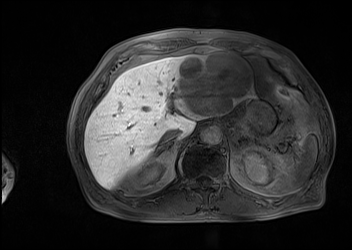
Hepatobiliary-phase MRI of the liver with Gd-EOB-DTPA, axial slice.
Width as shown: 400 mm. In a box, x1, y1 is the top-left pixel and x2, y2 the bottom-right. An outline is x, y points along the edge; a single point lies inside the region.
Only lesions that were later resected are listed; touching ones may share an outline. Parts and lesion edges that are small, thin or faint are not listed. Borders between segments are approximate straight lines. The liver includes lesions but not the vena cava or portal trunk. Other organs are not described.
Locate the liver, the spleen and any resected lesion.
The liver lies at outline 218,51 236,54 250,63 257,96 244,99 223,115 199,120 192,119 195,126 185,136 181,136 180,129 168,129 136,168 120,178 112,186 101,185 96,180 86,158 84,129 92,112 108,93 114,82 125,72 144,64 185,54 211,55. The spleen lies at outline 310,137 314,138 315,140 315,149 314,150 314,158 312,163 312,167 309,173 301,174 300,173 300,165 301,164 301,161 303,160 304,144 306,140. The liver lesion lies at outline 213,54 230,54 242,59 249,68 252,83 245,95 238,98 230,110 221,114 201,116 189,110 184,103 179,87 181,77 178,73 178,68 187,57 196,57 204,61, in Couinaud segment II, 85 mm across on this slice, hypointense relative to the liver.